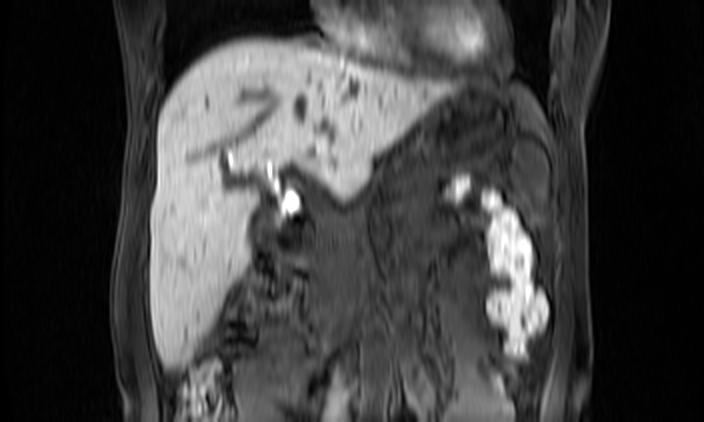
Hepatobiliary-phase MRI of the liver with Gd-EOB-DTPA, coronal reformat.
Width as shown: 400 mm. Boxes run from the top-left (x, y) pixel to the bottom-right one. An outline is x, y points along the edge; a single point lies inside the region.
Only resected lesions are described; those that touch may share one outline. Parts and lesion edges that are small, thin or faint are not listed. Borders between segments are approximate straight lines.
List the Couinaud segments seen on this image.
Couinaud segments I, II, IV, V and VIII.
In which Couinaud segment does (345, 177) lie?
Couinaud segment I.
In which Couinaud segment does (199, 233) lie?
Couinaud segment V.
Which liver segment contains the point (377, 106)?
Couinaud segment II.
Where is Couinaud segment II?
Outline 345,63 366,63 369,69 395,69 397,74 442,79 444,84 458,84 459,88 452,94 445,94 414,126 408,126 392,147 379,152 376,157 324,152 340,104 340,80.